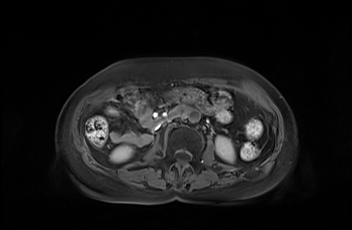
Hepatobiliary-phase MRI of the liver with Gd-EOB-DTPA, axial slice.
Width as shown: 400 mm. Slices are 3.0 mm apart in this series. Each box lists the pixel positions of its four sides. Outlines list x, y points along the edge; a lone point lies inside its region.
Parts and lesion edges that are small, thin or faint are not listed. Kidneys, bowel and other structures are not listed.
{"paraspinal muscle group": "box left=118, top=167, right=164, bottom=187 and point (169, 176) and outline (203, 171) (214, 172) (218, 175) (219, 180) (234, 176) (235, 180) (220, 185) (216, 185) (210, 180) (209, 185) (191, 190) (190, 186) (193, 182) (185, 180) (185, 175) (190, 172) (197, 177)"}